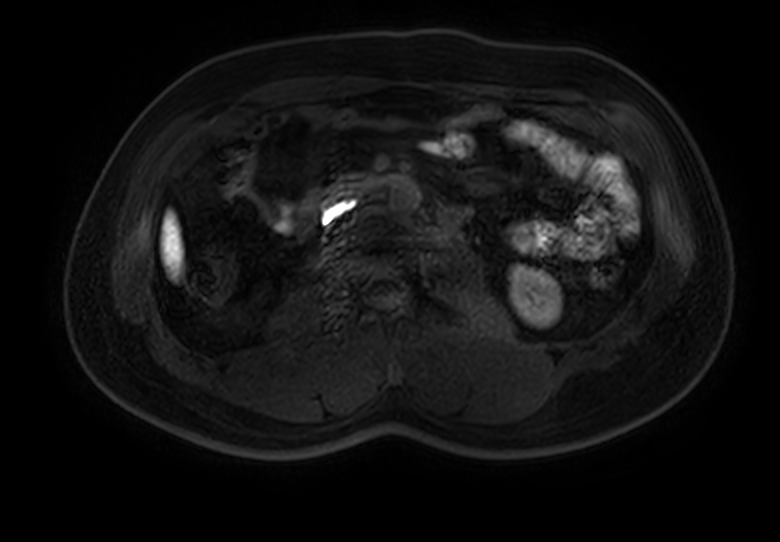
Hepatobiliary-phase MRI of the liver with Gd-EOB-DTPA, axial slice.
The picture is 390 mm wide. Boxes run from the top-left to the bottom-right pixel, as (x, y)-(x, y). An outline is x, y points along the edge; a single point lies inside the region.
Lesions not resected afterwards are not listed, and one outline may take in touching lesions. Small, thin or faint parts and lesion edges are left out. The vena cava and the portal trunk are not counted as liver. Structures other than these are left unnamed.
The liver occupies (162, 204)-(183, 279). The right paraspinal muscle group (erector spinae) is seen at (224, 328)-(389, 421). The left paraspinal muscle group (erector spinae) is seen at (400, 324)-(551, 425).
No resected lesion lies on this slice.